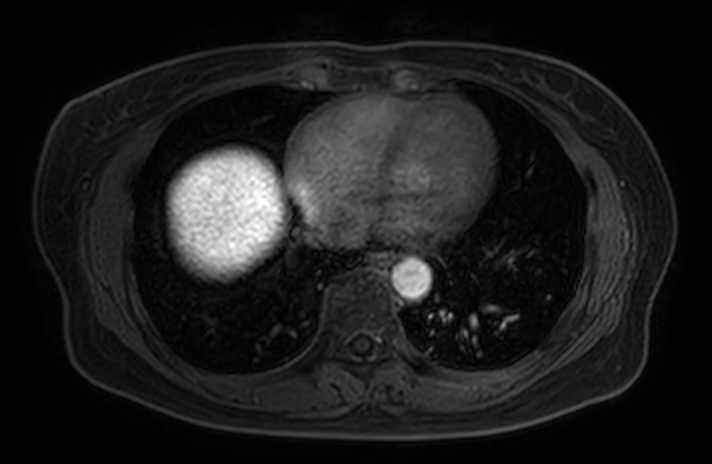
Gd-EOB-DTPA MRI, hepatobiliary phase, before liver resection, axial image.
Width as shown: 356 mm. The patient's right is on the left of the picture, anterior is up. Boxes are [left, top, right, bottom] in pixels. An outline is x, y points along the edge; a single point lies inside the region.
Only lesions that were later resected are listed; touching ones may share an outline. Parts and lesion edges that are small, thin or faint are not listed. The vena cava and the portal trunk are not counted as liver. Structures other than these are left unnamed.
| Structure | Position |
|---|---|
| liver | outline 226,152 253,156 265,166 279,198 281,215 277,235 251,263 227,275 214,275 202,271 178,245 172,223 172,190 196,162 |
No lesion that was later resected is cut by this slice.